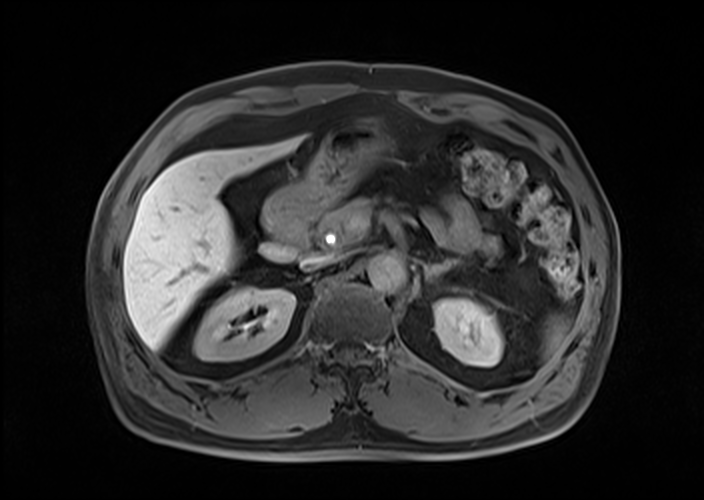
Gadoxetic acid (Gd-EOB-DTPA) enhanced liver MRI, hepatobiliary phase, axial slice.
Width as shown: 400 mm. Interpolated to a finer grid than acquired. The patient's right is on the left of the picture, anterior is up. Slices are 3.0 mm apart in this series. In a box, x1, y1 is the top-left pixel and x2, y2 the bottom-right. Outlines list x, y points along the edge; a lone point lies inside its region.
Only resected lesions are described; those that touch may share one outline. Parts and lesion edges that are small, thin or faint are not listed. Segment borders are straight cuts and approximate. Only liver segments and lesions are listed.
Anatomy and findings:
- Segment IV (left medial section): outline 296,138 299,145 296,145 285,155 270,159 255,169 234,175 223,185 200,159 202,152 209,152 210,150 263,148 272,144 291,142
- Segment V (right anterior section, inferior): x1=124 y1=156 x2=231 y2=269
- Segment VI (right posterior section, inferior): x1=124 y1=266 x2=221 y2=349